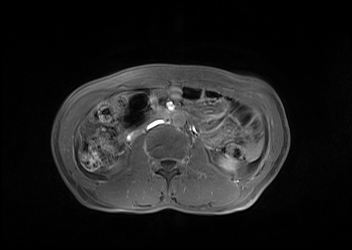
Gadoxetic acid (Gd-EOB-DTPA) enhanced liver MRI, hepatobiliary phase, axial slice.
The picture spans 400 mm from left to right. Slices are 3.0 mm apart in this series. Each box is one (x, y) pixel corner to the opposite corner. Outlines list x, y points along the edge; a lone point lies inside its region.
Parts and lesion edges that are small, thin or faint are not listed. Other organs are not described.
Right paraspinal muscle group: outline 145,173 150,173 152,179 161,179 165,181 165,189 161,192 160,201 155,205 142,205 135,201 133,206 108,205 104,200 98,196 98,187 101,183 120,182 121,180 133,178. Left paraspinal muscle group: (221, 191).